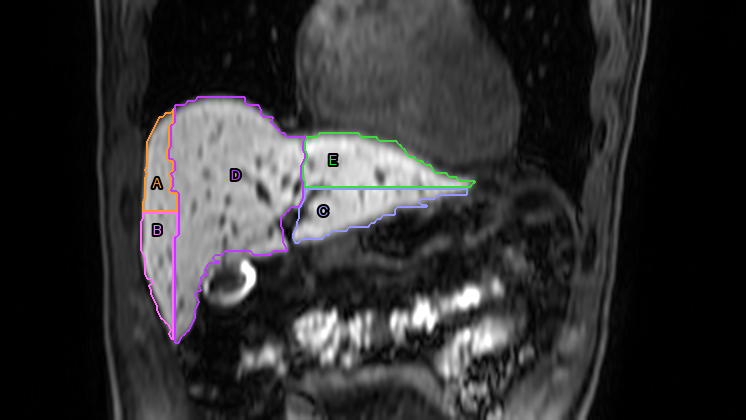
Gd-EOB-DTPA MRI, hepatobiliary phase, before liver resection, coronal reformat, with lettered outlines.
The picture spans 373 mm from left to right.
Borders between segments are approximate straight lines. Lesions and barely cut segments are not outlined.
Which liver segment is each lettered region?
A: Couinaud segment VIII
B: Couinaud segment V
C: Couinaud segment III
D: Couinaud segment IV
E: Couinaud segment II